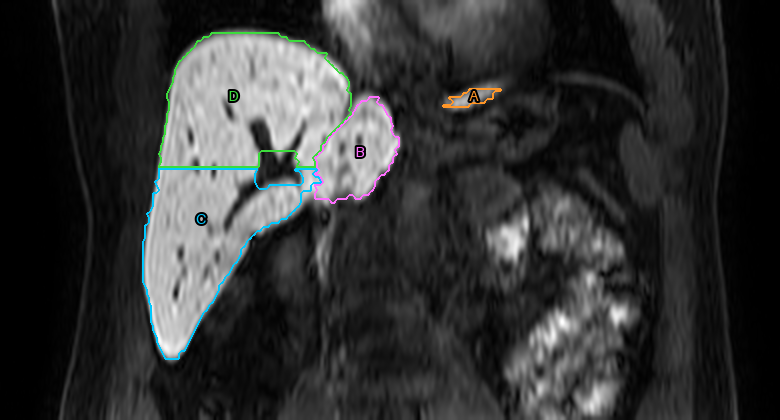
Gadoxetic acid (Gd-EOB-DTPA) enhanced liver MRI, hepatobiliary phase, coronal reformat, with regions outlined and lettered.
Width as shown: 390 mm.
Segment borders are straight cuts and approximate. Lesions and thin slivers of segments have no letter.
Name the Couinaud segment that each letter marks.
A: segment II
B: segment I
C: segment V
D: segment VIII